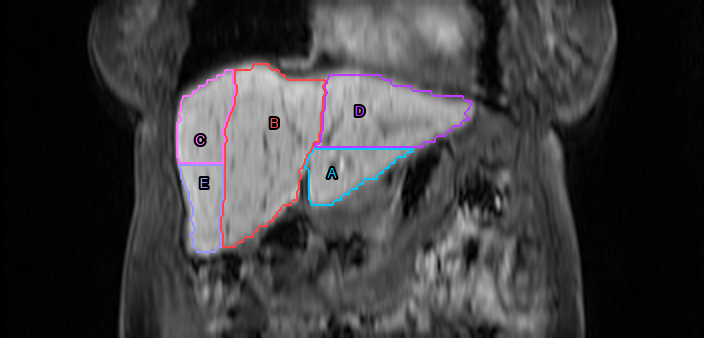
Liver MRI in the hepatobiliary phase after gadoxetic acid, coronal reformat, with lettered outlines.
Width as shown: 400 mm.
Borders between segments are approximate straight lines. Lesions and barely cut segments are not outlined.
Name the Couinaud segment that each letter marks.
A: S3
B: S4
C: S8
D: S2
E: S5